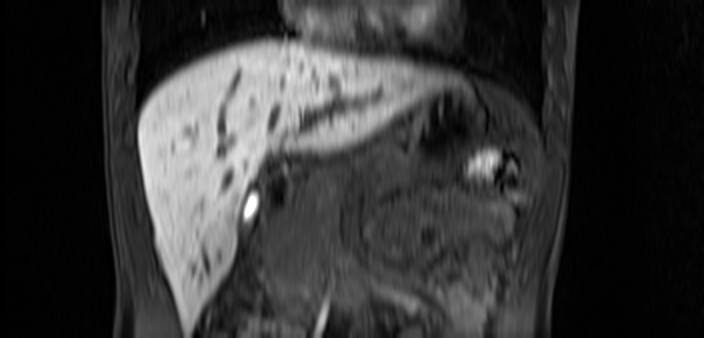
Hepatobiliary-phase MRI of the liver with Gd-EOB-DTPA, coronal reformatted image.
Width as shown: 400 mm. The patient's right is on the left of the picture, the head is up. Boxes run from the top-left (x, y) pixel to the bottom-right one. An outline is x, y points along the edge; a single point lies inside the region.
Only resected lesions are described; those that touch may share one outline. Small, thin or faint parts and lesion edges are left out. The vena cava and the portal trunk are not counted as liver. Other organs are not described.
Liver: outline 225,42 304,42 307,48 363,58 442,63 465,77 445,83 438,94 425,94 426,105 399,115 388,131 377,131 368,142 334,152 267,157 237,207 235,262 195,318 193,337 180,337 182,318 158,257 142,188 138,112 154,85 173,69.